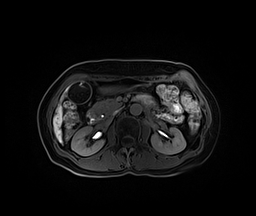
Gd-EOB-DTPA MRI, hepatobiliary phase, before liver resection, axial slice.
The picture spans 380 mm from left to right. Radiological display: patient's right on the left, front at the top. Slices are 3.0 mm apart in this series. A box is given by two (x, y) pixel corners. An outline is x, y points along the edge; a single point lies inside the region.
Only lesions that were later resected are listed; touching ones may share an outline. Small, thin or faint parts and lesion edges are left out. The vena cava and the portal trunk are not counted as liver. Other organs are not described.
{"liver": "outline (58, 108) (61, 109) (61, 122) (59, 126) (59, 129) (61, 134) (61, 141) (59, 141) (56, 136) (55, 130) (54, 129) (54, 124) (53, 123) (53, 119) (57, 112) (56, 111)", "right paraspinal musculature": "outline (108, 151) (111, 151) (114, 154) (120, 154) (123, 156) (125, 162) (123, 164) (122, 169) (84, 169) (79, 163) (79, 161) (82, 158) (98, 157) (100, 160) (103, 154)", "left paraspinal musculature": "outline (143, 151) (154, 154) (156, 159) (160, 156) (177, 156) (178, 160) (173, 165) (169, 165) (166, 167) (143, 167) (141, 169) (137, 169) (132, 163) (132, 156) (134, 154) (139, 154) (141, 157) (143, 155)"}
No resected lesion lies on this slice.